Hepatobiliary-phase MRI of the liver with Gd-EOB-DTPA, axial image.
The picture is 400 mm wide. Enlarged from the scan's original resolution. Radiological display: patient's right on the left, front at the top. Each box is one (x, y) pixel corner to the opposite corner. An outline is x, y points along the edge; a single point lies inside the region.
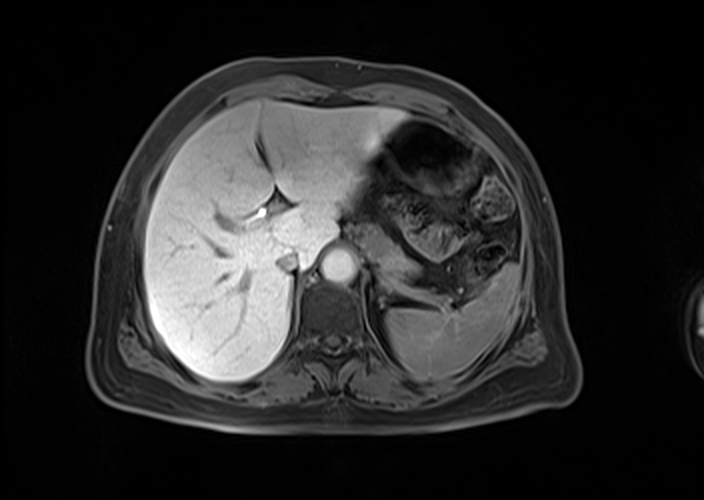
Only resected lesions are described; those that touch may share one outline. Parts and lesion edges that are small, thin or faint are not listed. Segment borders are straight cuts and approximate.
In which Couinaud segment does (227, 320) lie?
Segment 7.
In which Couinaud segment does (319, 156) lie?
Segment 3.
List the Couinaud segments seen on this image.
Segments 1, 3, 4, 7 and 8.